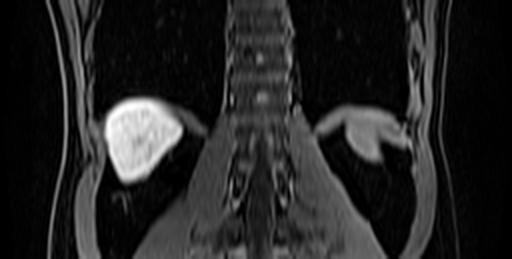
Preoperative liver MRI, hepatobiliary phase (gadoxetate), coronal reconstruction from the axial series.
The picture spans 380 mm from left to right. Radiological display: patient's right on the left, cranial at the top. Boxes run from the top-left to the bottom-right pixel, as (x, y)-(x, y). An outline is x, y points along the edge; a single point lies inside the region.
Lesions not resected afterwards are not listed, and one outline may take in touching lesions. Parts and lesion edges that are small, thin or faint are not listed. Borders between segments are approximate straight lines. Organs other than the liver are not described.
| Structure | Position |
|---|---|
| segment VI | outline (111, 113) (168, 113) (177, 122) (181, 132) (177, 140) (168, 149) (163, 150) (146, 173) (132, 181) (125, 181) (110, 156) (106, 140) (106, 122) |
| segment VII | outline (139, 97) (145, 101) (156, 101) (165, 112) (112, 112) (123, 101) (136, 101) |